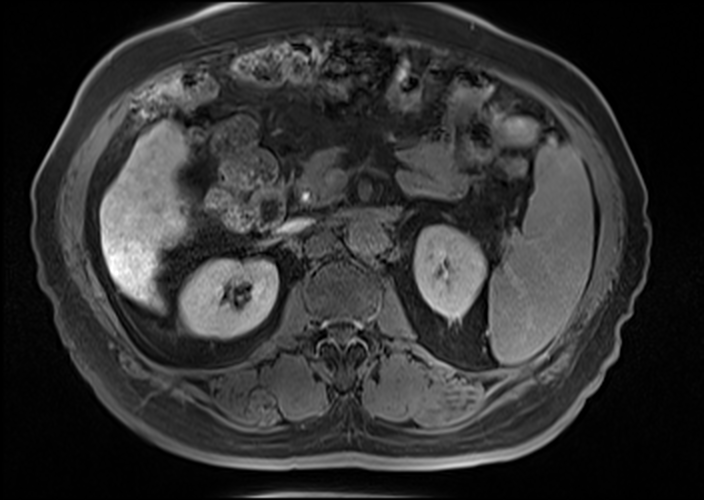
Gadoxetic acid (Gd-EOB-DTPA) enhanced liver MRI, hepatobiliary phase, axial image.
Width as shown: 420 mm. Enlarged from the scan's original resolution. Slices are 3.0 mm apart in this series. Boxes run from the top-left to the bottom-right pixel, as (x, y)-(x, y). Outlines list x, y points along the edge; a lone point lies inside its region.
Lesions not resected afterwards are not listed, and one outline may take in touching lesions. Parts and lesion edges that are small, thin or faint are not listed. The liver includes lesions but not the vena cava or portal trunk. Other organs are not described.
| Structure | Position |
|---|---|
| liver | (100, 122)-(185, 311) |
| spleen | (492, 146)-(593, 361) |
| right paraspinal muscle group | (210, 354)-(333, 425) |
| left paraspinal muscle group | (356, 356)-(485, 427) |
No lesion that was later resected is cut by this slice.